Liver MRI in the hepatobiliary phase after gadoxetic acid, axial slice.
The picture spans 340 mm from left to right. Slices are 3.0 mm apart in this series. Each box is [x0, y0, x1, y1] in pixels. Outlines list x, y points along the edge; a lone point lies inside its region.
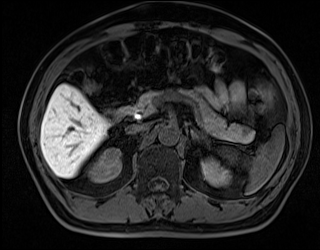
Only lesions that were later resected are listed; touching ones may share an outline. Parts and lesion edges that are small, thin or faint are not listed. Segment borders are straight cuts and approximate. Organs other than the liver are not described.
On this slice:
- Couinaud segment V: outline 61,83 68,84 78,90 93,108 112,126 109,127 106,131 41,131 48,102 55,89
- Couinaud segment VI: outline 41,132 106,132 108,136 98,145 75,176 62,178 53,172 42,153 40,146
This slice passes through no resected lesion.